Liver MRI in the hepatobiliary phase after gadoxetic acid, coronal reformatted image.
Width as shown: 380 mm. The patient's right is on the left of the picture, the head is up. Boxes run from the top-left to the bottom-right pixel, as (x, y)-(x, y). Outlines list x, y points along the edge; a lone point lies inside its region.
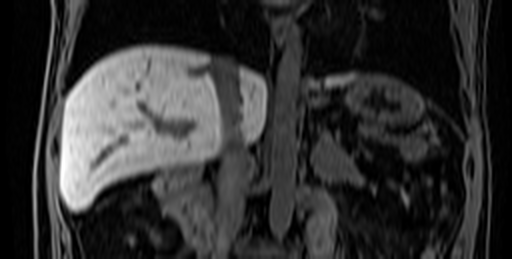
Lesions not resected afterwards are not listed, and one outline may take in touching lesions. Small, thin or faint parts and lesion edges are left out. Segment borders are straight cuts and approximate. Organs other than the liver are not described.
S1 lies at (252, 93). S5 lies at (94, 153). S8: (151, 83).
No resected lesion lies on this slice.